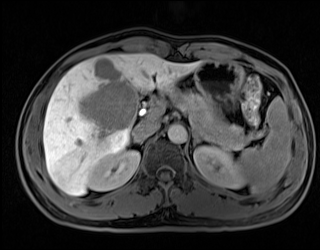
Preoperative liver MRI, hepatobiliary phase (gadoxetate), axial image.
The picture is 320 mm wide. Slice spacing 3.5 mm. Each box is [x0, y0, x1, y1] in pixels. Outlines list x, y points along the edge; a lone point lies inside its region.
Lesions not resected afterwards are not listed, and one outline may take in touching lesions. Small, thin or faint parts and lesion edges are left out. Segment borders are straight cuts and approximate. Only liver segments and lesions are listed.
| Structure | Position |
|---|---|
| segment 3 | (167, 72) |
| segment 4 | (138, 68) |
| segment 5 | (94, 101) |
| segment 6 | (69, 163) |
| liver lesion | [76, 57, 139, 139]; in segment 5; measuring 83 mm on this slice; hypointense relative to the liver |